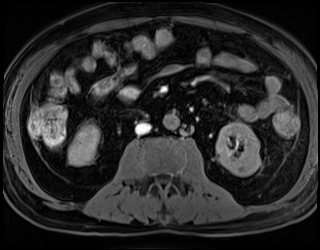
Liver MRI in the hepatobiliary phase after gadoxetic acid, transverse slice.
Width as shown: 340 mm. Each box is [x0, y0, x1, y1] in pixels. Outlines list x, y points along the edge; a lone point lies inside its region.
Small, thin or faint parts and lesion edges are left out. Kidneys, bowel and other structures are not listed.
The right paraspinal muscle group occupies outline 126,187 129,189 129,194 137,191 140,196 153,197 159,205 156,216 149,217 147,221 142,221 136,217 122,221 94,215 85,209 88,203 115,196. The left paraspinal muscle group lies at outline 189,191 201,193 203,196 224,198 236,203 241,209 237,214 228,217 207,219 203,221 195,221 192,218 189,218 179,221 168,207 168,200 172,196 180,193 186,195.